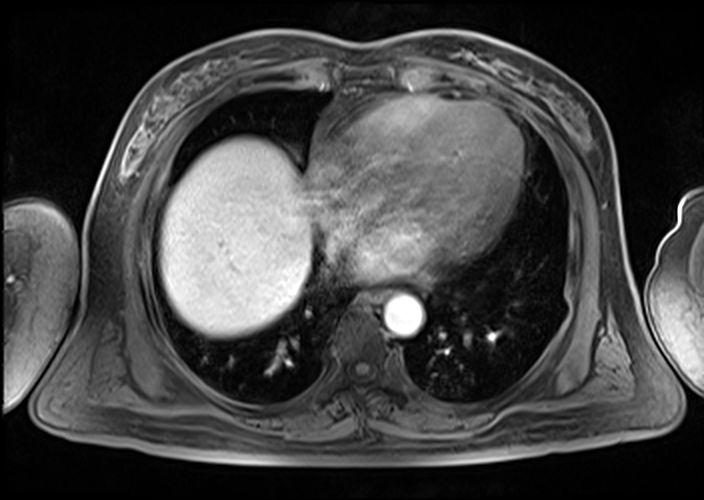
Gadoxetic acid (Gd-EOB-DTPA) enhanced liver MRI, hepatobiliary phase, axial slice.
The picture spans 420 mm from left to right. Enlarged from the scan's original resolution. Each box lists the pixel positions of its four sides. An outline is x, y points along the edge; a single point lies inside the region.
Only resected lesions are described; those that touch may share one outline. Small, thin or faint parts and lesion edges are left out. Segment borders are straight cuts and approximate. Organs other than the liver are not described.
Couinaud segment IV lies at outline (230, 138) (255, 138) (267, 142) (289, 162) (293, 187) (305, 208) (307, 243) (302, 243) (275, 221) (260, 215) (192, 169) (210, 148). Couinaud segment VII lies at outline (286, 290) (295, 290) (295, 293) (291, 294) (281, 311) (255, 325) (235, 329) (206, 329) (194, 323) (178, 305) (178, 302) (275, 294). Couinaud segment VIII: outline (190, 170) (211, 180) (302, 244) (307, 244) (307, 265) (297, 289) (174, 301) (162, 271) (164, 220) (176, 188).